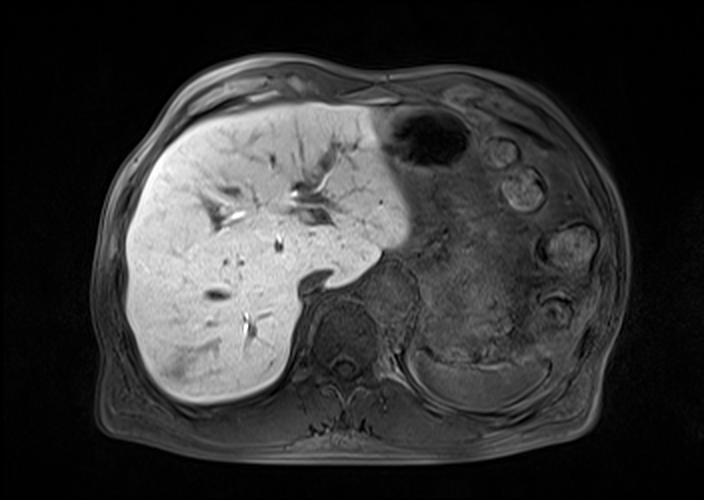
Gadoxetic acid (Gd-EOB-DTPA) enhanced liver MRI, hepatobiliary phase, axial slice.
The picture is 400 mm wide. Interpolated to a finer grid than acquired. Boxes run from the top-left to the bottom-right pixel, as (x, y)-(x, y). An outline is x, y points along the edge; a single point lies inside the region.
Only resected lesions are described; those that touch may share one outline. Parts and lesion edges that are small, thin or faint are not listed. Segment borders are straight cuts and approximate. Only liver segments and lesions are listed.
{"segment I (caudate lobe)": "(328, 247)", "segment II (left lateral section, superior)": "(360, 198)", "segment IV (left medial section)": "(262, 154)", "segment VII (right posterior section, superior)": "(205, 345)", "segment VIII (right anterior section, superior)": "(189, 230)", "hepatic lesion": "(168, 362)-(187, 383); lying in segment VII; 13 mm across on this slice; hypointense to the surrounding liver"}